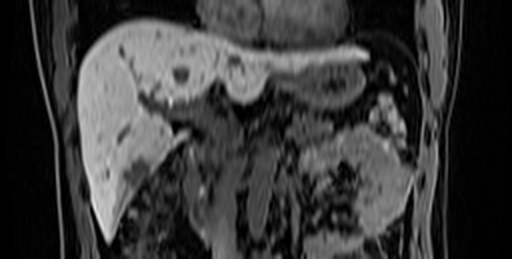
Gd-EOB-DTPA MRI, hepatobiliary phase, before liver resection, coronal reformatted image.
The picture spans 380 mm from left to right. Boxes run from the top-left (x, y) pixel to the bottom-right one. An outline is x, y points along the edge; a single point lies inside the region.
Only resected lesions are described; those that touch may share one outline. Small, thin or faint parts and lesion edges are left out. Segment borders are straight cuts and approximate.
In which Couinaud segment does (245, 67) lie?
Segment II.
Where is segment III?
Outline 224,85 263,85 263,87 252,100 247,100 245,104 236,104 224,92.
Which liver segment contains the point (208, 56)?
Segment IV.
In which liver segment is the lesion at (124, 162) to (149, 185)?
Segment V.
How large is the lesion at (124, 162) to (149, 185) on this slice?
About 23 mm.
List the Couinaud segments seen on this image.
Segments I, II, III, IV, V and VIII.
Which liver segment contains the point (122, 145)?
Segment V.
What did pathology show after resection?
Intrahepatic cholangiocarcinoma.